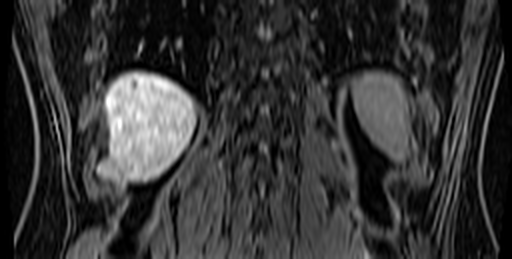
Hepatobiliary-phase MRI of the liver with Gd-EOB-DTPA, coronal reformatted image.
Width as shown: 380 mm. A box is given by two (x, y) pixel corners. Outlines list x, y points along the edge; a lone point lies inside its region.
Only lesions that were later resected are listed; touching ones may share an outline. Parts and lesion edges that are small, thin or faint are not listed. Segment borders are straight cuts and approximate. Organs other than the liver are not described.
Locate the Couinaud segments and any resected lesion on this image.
Segment VI is seen at (98, 97)-(195, 181). Segment VII: (108, 73)-(185, 96).
No lesion that was later resected is cut by this slice.